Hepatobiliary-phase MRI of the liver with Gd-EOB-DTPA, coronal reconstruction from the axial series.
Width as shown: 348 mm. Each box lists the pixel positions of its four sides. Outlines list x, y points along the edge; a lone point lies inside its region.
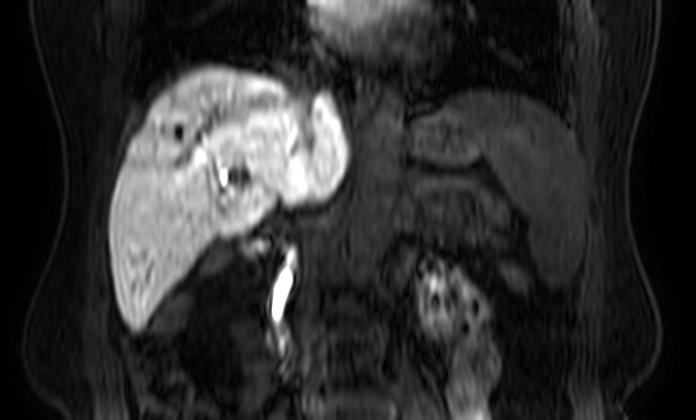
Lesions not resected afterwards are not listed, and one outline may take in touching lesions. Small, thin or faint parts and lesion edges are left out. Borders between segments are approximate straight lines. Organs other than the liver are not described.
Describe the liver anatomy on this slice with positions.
Segment I lies at outline (317, 92) (329, 93) (345, 133) (343, 138) (349, 145) (343, 174) (335, 190) (324, 199) (283, 203) (282, 160) (295, 140) (306, 138). Segment V is seen at outline (126, 160) (281, 160) (281, 191) (273, 197) (273, 210) (259, 215) (248, 235) (217, 235) (193, 266) (165, 289) (140, 327) (128, 322) (110, 250) (110, 205) (118, 169). Segment VII is seen at outline (209, 68) (216, 68) (219, 72) (219, 78) (214, 83) (208, 87) (191, 87) (186, 95) (178, 95) (193, 76) (199, 72) (206, 72). Segment VIII lies at outline (220, 72) (240, 72) (243, 76) (270, 80) (291, 101) (297, 113) (297, 134) (284, 159) (124, 158) (130, 150) (128, 145) (146, 126) (152, 109) (161, 100) (186, 96) (191, 88) (208, 88) (220, 78).
No lesion that was later resected is cut by this slice.